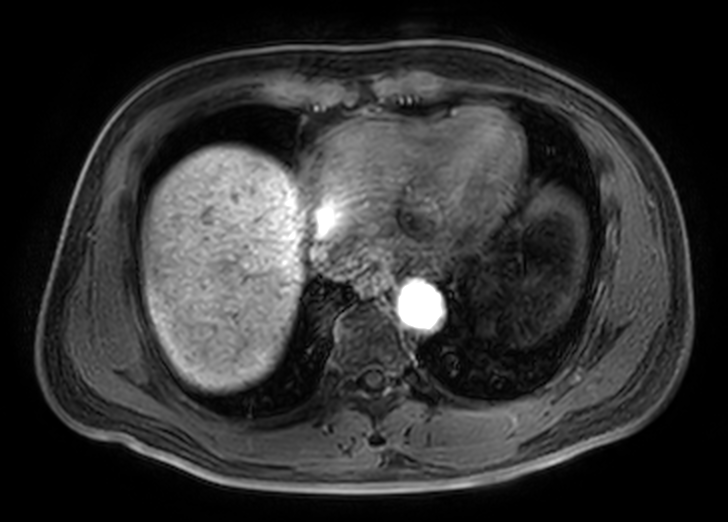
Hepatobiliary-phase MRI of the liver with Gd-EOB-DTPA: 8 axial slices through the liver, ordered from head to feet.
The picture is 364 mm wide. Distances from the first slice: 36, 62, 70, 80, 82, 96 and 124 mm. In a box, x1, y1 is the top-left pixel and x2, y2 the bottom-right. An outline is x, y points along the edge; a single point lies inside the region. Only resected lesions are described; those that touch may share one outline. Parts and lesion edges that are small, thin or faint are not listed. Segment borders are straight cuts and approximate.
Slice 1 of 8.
Cuts S4, S7 and S8.
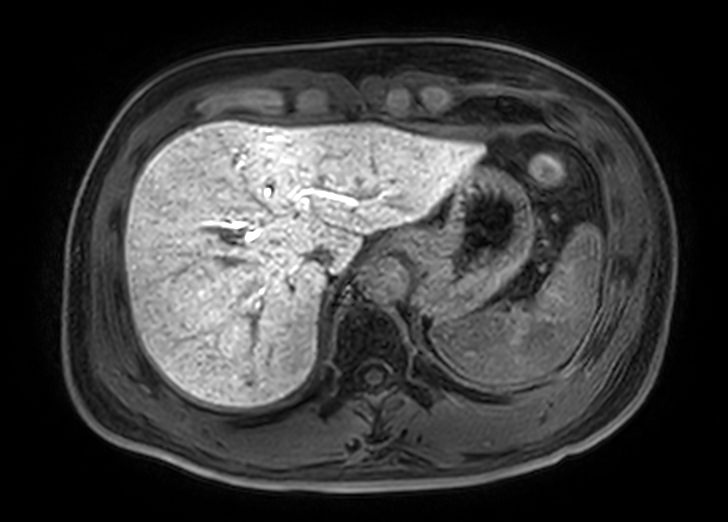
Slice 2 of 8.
Cuts S1, S2, S4, S7 and S8.
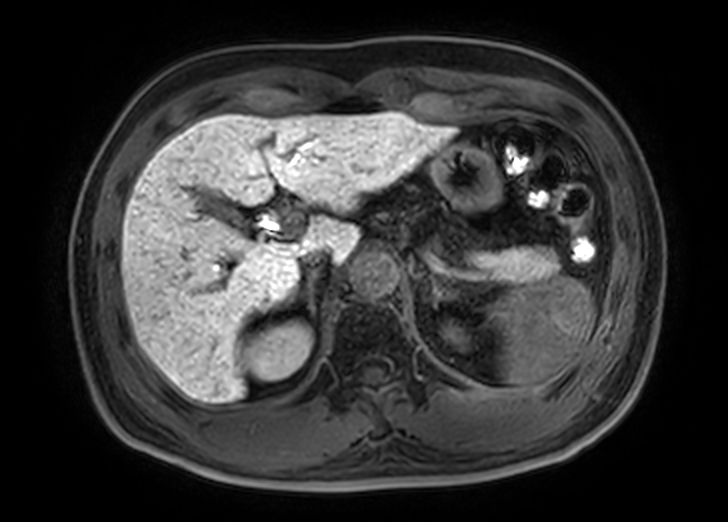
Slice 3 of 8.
Cuts S1, S3, S4, S5 and S6.
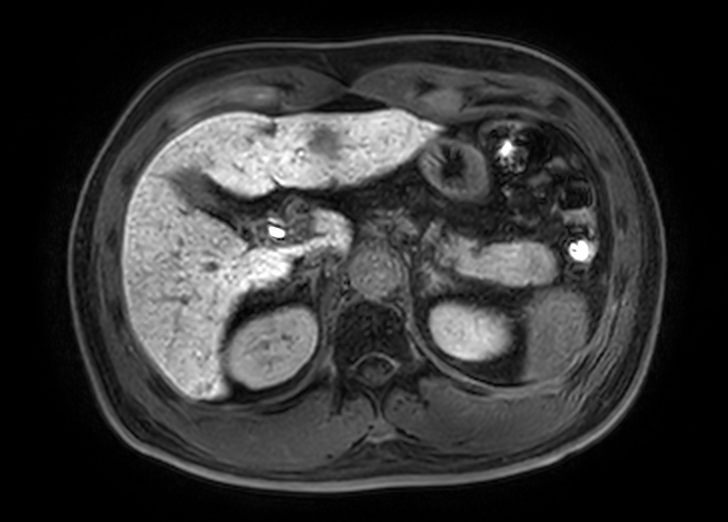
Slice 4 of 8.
Cuts S1, S3, S4, S5 and S6. Hepatic lesion 1 at x1=308 y1=126 x2=343 y2=159, located in S3, longest diameter 20 mm here, hypointense relative to the liver. Hepatic lesion 2 at x1=328 y1=176 x2=337 y2=185, located in S3, 6 mm across on this slice, hypointense to the surrounding liver.
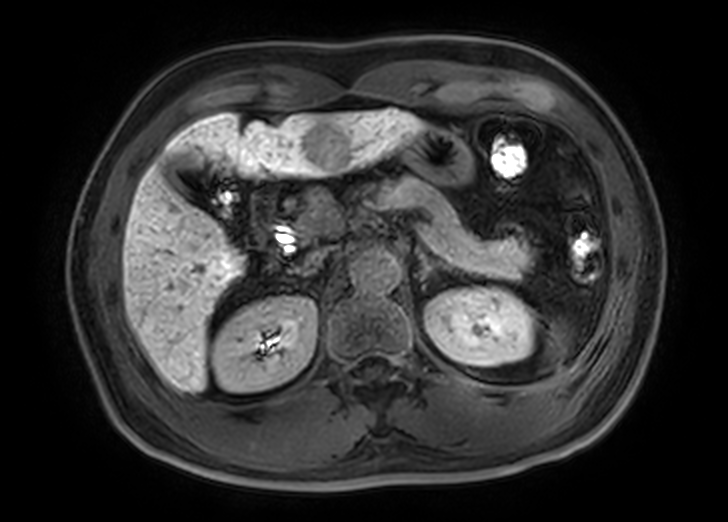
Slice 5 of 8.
Cuts S3, S4, S5 and S6. Hepatic lesion 1 at x1=302 y1=122 x2=353 y2=171, lying in S3, 27 mm across on this slice, hypointense relative to the liver.
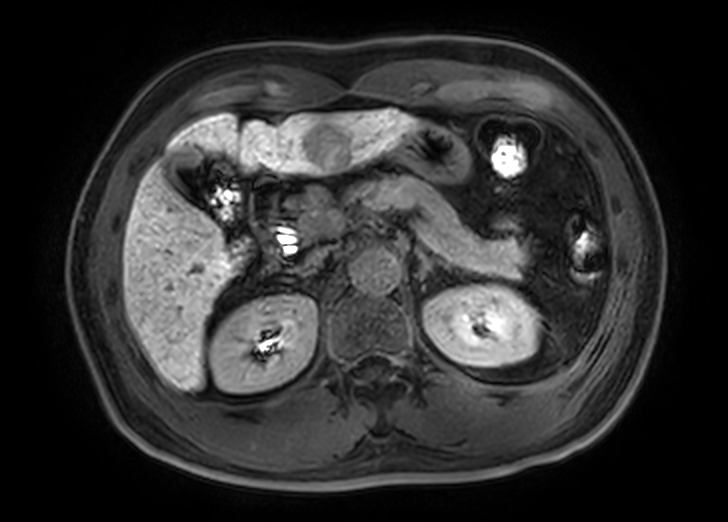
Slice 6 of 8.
Cuts S3, S4, S5 and S6. Hepatic lesion 1 at x1=302 y1=124 x2=353 y2=173, lying in S3, measuring 28 mm on this slice, hypointense to the surrounding liver.
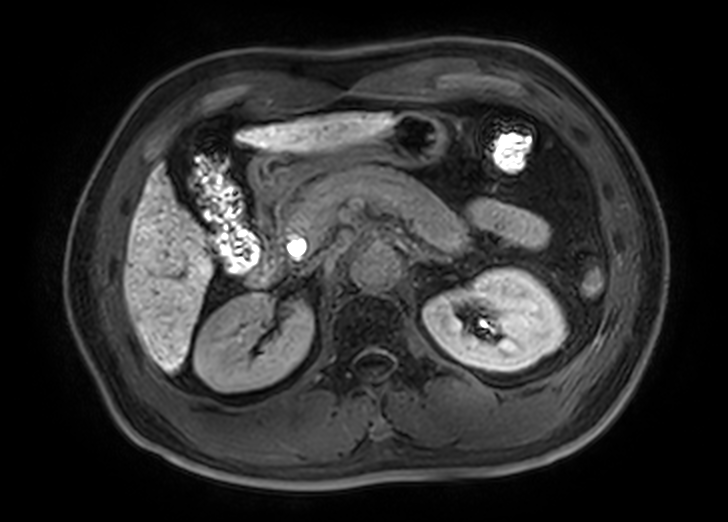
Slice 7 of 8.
Cuts S3, S5 and S6.
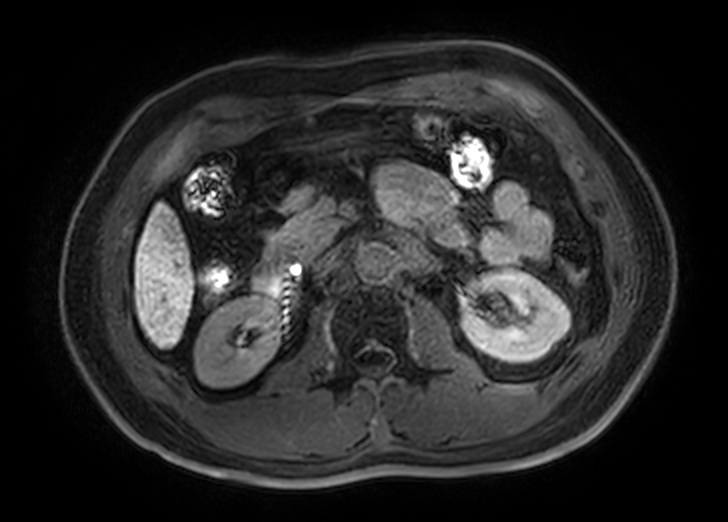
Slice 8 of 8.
Cuts the liver.
Impression: hepatic lesion 1 in S3, up to 28 mm across; hepatic lesion 2 in S3, up to 6 mm across; later resected.